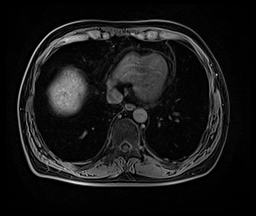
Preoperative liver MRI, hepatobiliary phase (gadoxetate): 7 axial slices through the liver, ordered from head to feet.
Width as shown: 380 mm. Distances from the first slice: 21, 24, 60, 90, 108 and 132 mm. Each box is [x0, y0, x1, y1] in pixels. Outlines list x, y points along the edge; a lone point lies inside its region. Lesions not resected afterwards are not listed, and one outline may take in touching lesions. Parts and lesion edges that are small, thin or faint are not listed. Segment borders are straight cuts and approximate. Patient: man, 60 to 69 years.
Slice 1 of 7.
Cuts segments IV and VIII.
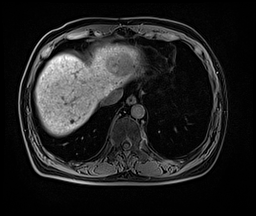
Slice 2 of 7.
Cuts segments II, IV, VII and VIII. Focal liver lesion at [106, 53, 133, 76], located in segment II, longest diameter 44 mm here, darker than the surrounding parenchyma.
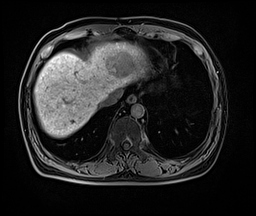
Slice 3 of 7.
Cuts segments II, IV, VII and VIII. Focal liver lesion at [103, 52, 133, 77], located in segment II, measuring 47 mm on this slice, hypointense relative to the liver.
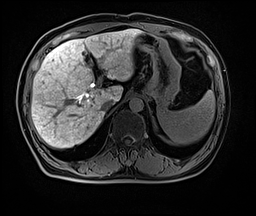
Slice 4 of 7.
Cuts segments I, III, IV, VII and VIII.
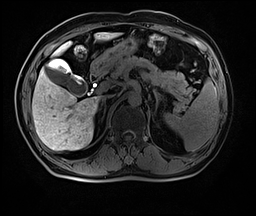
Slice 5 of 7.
Cuts segments III, IV, V and VI.
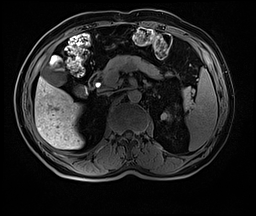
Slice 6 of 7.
Cuts segments V and VI.
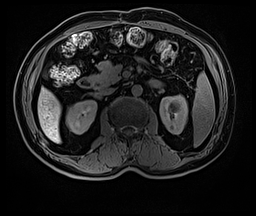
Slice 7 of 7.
Cuts the liver.
Impression: focal liver lesion in segment II, up to 47 mm across; later resected. Pathology after resection: hepatocellular carcinoma. Non-tumoral liver on pathology: fibrosis or cirrhosis.